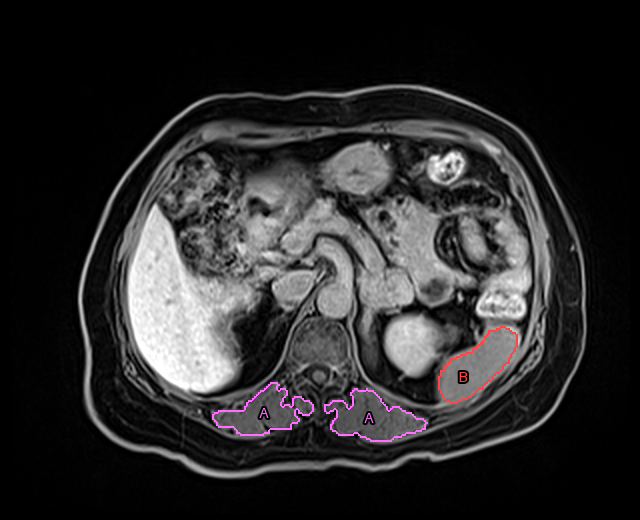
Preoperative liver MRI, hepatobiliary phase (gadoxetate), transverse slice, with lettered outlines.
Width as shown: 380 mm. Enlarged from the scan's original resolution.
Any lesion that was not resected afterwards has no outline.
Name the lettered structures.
A: back muscle group (paraspinal)
B: spleen